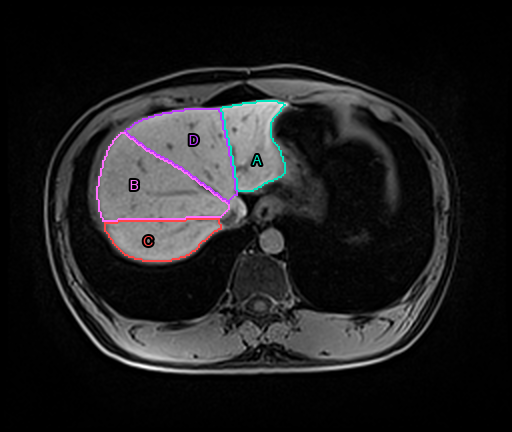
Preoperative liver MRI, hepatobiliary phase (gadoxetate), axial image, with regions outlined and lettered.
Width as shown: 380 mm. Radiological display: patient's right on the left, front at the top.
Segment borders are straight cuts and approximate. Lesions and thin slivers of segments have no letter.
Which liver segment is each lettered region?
A: segment II (left lateral section, superior)
B: segment VIII (right anterior section, superior)
C: segment VII (right posterior section, superior)
D: segment IV (left medial section)